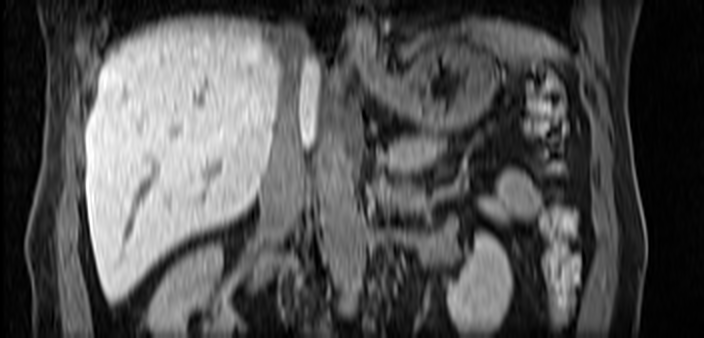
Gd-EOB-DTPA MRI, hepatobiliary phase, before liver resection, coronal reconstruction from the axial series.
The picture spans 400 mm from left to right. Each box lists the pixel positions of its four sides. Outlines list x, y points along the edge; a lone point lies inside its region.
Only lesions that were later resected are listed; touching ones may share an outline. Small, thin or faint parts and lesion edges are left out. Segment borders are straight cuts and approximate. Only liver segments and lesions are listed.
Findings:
- Segment I: outline (303, 58) (316, 58) (319, 64) (319, 93) (315, 112) (315, 135) (308, 147) (302, 141) (300, 122) (298, 120)
- Segment V: outline (87, 126) (271, 127) (271, 141) (253, 199) (228, 221) (201, 226) (198, 231) (189, 231) (186, 237) (173, 242) (129, 286) (125, 299) (118, 305) (111, 305) (98, 273) (90, 230) (86, 194)
- Segment VIII: outline (182, 11) (223, 11) (225, 16) (250, 16) (253, 25) (259, 27) (279, 64) (273, 125) (89, 126) (98, 98) (98, 80) (110, 54) (118, 51) (118, 43) (137, 26) (155, 26) (165, 16) (180, 16)